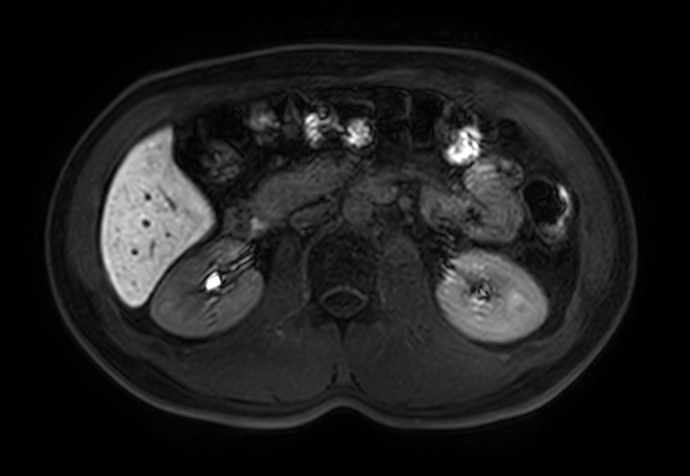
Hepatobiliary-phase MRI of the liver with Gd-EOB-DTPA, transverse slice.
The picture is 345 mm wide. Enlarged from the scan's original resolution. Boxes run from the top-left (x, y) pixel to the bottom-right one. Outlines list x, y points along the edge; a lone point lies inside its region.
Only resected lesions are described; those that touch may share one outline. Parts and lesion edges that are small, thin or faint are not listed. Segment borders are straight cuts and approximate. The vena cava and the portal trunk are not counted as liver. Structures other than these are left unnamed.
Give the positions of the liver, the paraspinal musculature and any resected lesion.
The liver is seen at (102, 130) to (211, 305). Right paraspinal musculature: (182, 330) to (331, 397). The left paraspinal musculature lies at (350, 330) to (503, 403).